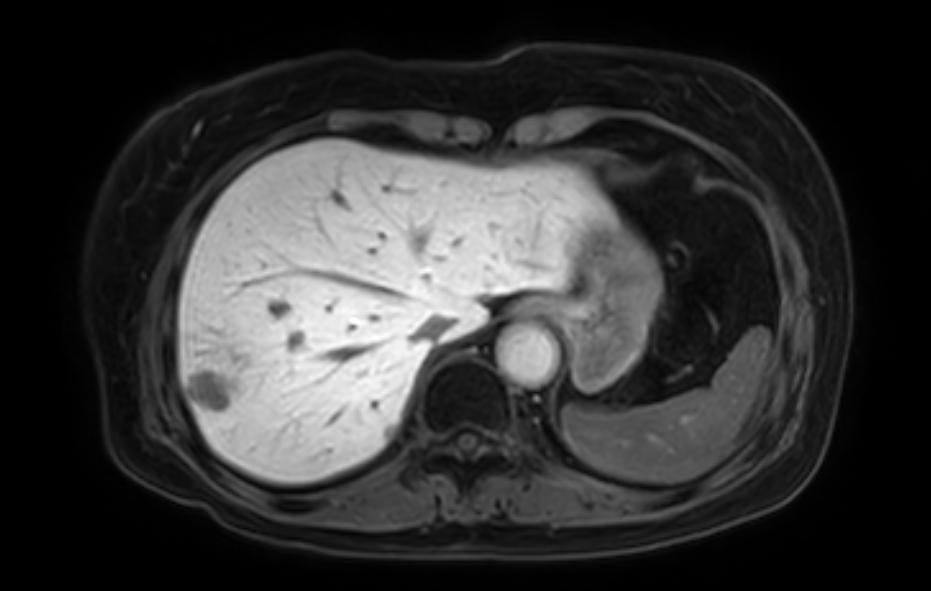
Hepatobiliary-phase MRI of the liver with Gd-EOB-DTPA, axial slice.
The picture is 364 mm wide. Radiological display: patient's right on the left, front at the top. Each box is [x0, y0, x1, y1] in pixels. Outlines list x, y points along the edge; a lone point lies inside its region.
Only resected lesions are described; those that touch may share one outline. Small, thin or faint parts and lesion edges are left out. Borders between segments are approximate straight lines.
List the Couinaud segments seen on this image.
Segments I, II, IV, VII and VIII.
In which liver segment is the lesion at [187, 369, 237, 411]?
Segment VII.
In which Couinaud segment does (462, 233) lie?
Segment II.